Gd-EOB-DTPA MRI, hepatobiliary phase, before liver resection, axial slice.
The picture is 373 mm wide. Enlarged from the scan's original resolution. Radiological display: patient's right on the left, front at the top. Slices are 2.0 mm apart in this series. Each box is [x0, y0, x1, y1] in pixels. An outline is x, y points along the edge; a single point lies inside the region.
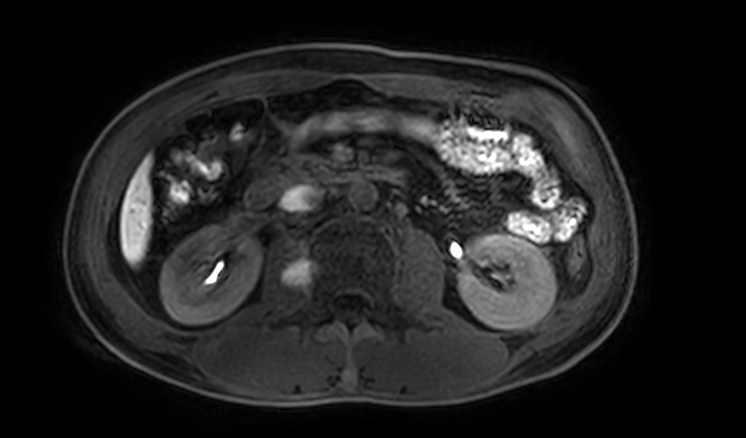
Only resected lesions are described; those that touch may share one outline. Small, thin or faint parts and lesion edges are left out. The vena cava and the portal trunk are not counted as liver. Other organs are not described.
The liver is seen at [120, 152, 155, 265]. The right paraspinal musculature occupies [194, 326, 345, 393]. Left paraspinal musculature: [354, 330, 505, 393].